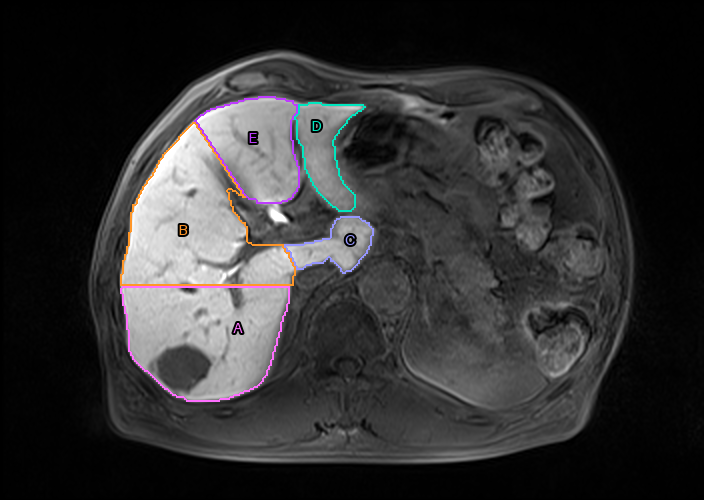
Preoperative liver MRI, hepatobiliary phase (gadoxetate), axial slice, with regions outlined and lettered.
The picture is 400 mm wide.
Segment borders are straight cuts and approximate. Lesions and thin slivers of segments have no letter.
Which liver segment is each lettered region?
A: segment VI
B: segment V
C: segment I
D: segment III
E: segment IV